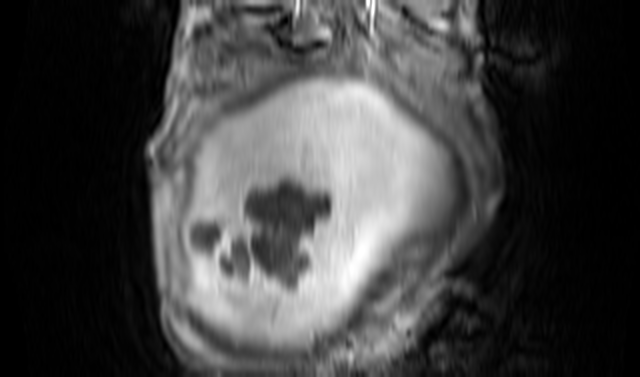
Hepatobiliary-phase MRI of the liver with Gd-EOB-DTPA, coronal reformatted image.
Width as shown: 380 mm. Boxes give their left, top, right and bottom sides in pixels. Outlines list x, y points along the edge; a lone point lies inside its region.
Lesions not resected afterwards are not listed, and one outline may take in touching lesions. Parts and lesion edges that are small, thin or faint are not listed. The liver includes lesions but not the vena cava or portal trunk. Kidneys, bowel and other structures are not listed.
The liver occupies left=182, top=77, right=457, bottom=352. The liver lesion occupies left=188, top=213, right=225, bottom=258 and left=220, top=183, right=333, bottom=288, longest diameter 80 mm here (largest piece), hypointense to the surrounding liver.